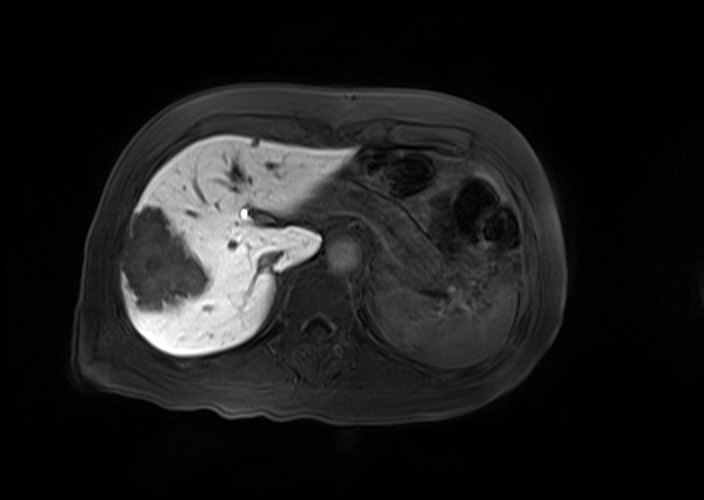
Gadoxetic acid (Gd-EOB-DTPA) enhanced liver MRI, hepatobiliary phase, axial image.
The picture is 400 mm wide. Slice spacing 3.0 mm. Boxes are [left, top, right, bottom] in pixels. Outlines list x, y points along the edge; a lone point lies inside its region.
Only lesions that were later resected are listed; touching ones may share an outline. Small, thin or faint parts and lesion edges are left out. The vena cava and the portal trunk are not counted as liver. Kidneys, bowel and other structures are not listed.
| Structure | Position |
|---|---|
| liver | outline 218,134 357,149 283,213 256,207 248,193 252,178 233,166 231,187 247,206 239,208 244,222 301,226 321,243 283,271 274,271 283,251 257,256 257,267 273,281 249,339 176,353 150,341 124,309 122,236 150,176 190,144 |
| spleen | outline 504,292 511,294 511,317 507,318 503,335 489,351 469,363 440,363 426,357 420,347 422,344 465,326 474,318 487,316 |
| lesion | outline 146,206 163,210 169,220 169,233 177,232 183,236 201,260 209,278 207,287 199,295 184,297 175,307 168,307 164,301 159,309 138,309 136,294 128,287 124,260 132,220; 60 mm across on this slice; darker than the surrounding parenchyma |